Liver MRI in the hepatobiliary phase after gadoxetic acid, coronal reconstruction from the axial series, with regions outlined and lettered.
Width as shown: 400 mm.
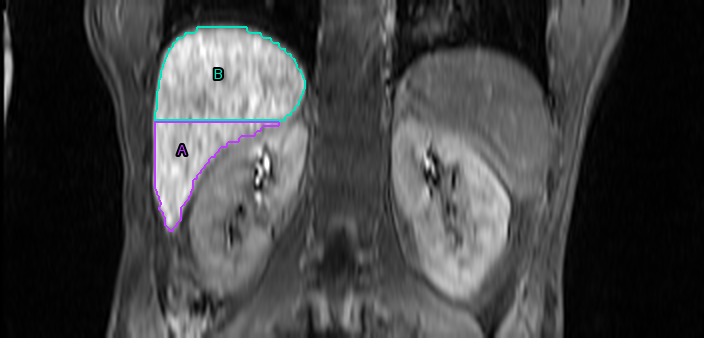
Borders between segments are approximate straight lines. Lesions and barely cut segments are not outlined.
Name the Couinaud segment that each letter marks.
A: Couinaud segment VI
B: Couinaud segment VII